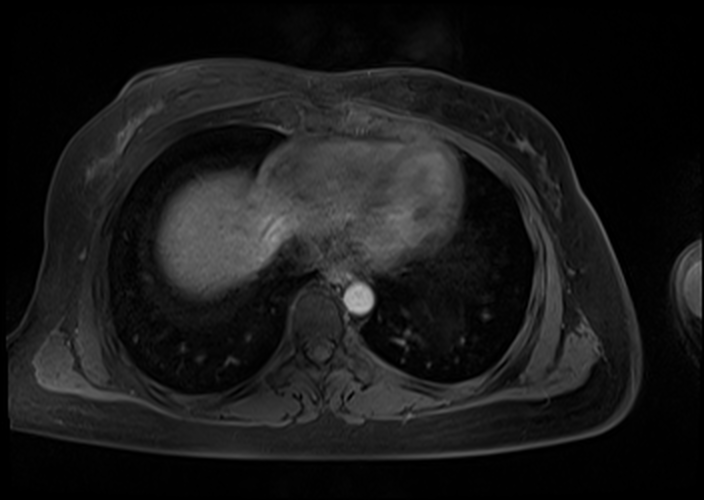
Gadoxetic acid (Gd-EOB-DTPA) enhanced liver MRI, hepatobiliary phase, axial slice.
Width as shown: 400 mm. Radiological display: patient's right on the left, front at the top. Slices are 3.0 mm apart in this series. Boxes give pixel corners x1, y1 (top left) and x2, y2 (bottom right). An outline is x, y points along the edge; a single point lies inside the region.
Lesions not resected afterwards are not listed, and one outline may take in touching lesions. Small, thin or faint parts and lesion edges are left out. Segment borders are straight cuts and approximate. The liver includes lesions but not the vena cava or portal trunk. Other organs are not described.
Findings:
- Liver: outline 210,180 235,180 246,192 259,194 265,200 265,233 271,240 271,253 245,275 213,287 190,289 174,281 168,273 162,259 160,238 174,202 182,194
No resected lesion lies on this slice.